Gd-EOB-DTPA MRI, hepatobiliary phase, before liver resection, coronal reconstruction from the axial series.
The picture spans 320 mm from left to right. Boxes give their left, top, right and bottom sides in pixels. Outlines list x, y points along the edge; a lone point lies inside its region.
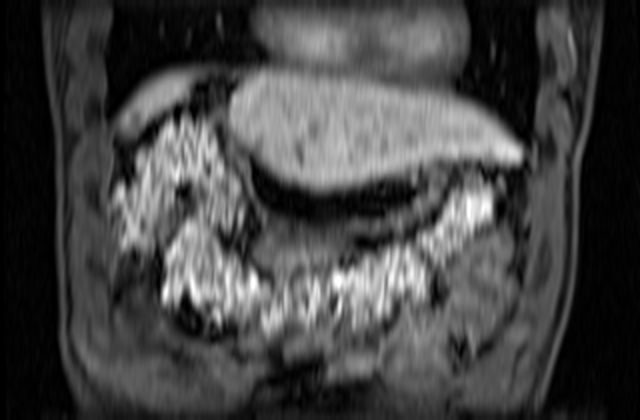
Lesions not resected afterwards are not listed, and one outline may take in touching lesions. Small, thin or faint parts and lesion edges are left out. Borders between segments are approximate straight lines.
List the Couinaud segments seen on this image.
Segments 2, 3, 4 and 8.
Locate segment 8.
Outline (157, 77) (171, 78) (173, 92) (171, 103) (163, 104) (160, 111) (153, 111) (150, 118) (143, 118) (140, 125) (123, 125) (122, 120) (128, 106) (134, 103) (138, 92) (144, 91) (147, 84) (154, 84).
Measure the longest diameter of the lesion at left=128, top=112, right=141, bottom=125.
About 8 mm.
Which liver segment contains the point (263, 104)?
Segment 4.